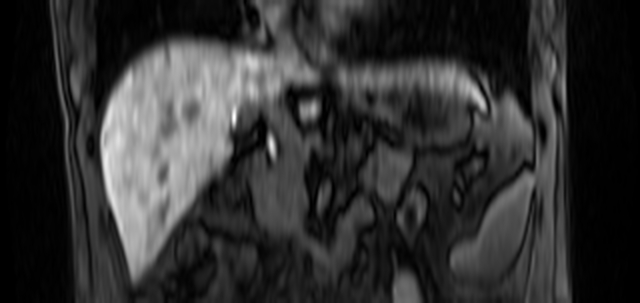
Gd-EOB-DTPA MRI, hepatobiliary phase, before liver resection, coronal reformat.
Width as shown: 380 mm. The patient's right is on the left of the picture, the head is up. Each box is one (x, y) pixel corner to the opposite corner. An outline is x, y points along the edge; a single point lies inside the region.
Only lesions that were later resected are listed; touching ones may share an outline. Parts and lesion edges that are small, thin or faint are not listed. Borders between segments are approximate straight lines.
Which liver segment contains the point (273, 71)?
Couinaud segment IV.
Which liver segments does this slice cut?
Couinaud segments II, IV, V and VIII.